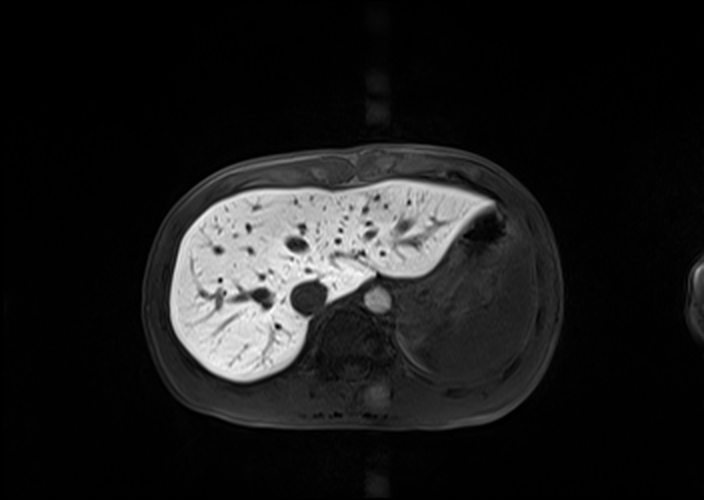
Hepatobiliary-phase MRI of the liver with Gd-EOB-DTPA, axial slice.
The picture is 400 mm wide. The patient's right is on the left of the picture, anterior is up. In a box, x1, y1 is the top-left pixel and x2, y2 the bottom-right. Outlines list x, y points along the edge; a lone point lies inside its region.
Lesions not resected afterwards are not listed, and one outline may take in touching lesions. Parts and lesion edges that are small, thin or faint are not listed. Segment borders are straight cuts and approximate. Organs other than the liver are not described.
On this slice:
- Couinaud segment I: (348, 274)
- Couinaud segment II: (403, 228)
- Couinaud segment IV: (322, 217)
- Couinaud segment VII: (240, 337)
- Couinaud segment VIII: (246, 242)